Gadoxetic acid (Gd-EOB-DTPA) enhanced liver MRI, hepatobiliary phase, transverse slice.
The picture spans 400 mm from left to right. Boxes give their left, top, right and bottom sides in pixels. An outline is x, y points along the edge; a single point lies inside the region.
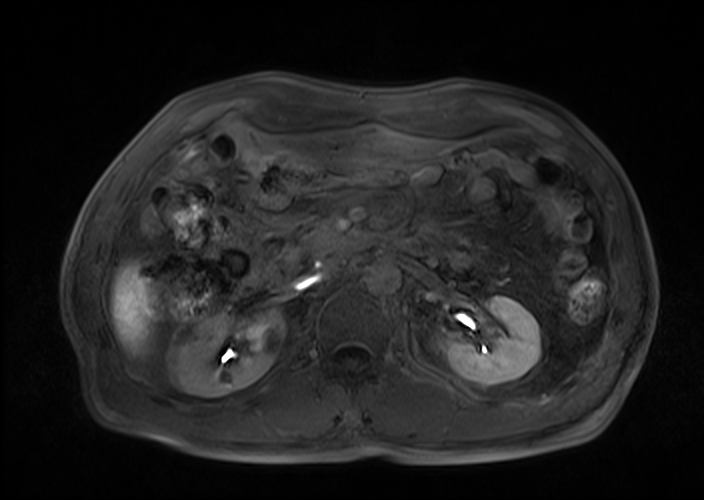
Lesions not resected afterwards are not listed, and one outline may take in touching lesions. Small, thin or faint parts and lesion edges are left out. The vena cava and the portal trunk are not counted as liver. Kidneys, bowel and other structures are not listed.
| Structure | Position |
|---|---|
| liver | left=116, top=272, right=145, bottom=347 |
| right paraspinal muscle group (erector spinae) | left=194, top=378, right=343, bottom=439 |
| left paraspinal muscle group (erector spinae) | (406, 409) |
This slice passes through no resected lesion.